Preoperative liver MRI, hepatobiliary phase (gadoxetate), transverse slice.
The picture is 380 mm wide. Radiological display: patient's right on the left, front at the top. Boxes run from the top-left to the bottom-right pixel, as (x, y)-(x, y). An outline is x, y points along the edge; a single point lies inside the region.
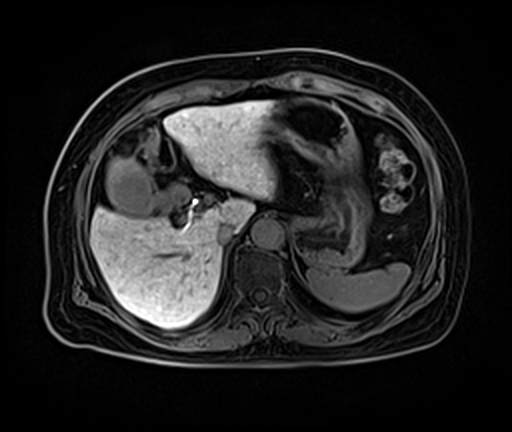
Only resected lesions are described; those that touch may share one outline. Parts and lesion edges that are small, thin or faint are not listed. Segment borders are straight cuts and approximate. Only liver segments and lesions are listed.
{"Couinaud segment I": "outline (228, 198) (245, 198) (255, 206) (249, 219) (239, 229) (229, 223) (214, 225) (206, 217) (206, 212) (210, 208) (225, 202)", "Couinaud segment III": "outline (256, 100) (271, 102) (259, 132) (259, 147) (273, 174) (273, 191) (267, 197) (252, 197) (200, 173) (194, 167) (186, 148) (168, 133) (164, 125) (164, 120) (170, 114) (184, 108) (227, 106)", "Couinaud segment V": "outline (96, 208) (121, 214) (126, 218) (165, 218) (176, 230) (181, 230) (205, 216) (217, 226) (217, 233) (213, 243) (102, 273) (90, 245) (90, 228)", "Couinaud segment VI": "outline (214, 242) (221, 248) (221, 265) (215, 293) (209, 305) (197, 317) (183, 325) (164, 327) (132, 313) (116, 299) (104, 277) (104, 274) (110, 272) (159, 260)"}
No lesion that was later resected is cut by this slice.